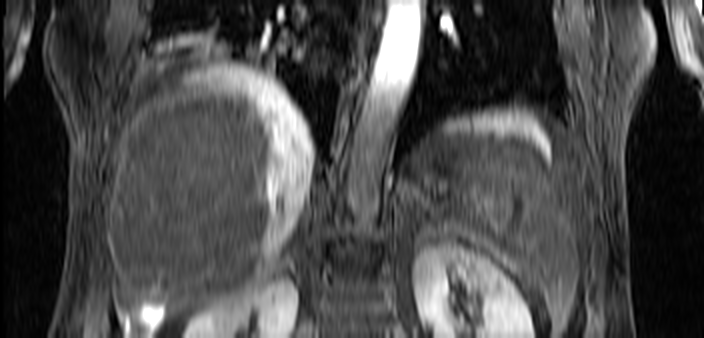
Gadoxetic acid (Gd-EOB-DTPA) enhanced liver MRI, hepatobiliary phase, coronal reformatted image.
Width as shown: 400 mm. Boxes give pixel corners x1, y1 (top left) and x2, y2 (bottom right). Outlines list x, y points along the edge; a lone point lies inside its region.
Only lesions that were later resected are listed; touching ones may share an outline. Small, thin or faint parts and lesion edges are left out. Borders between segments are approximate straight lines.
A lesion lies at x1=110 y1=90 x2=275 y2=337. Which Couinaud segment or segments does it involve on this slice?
Segment V with extension into segment VIII.
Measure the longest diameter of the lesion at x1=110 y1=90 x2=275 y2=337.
About 154 mm.
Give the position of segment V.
Outline 118,180 257,180 257,273 240,284 217,289 214,295 203,295 186,305 169,305 151,337 122,337 126,323 112,304 116,265 106,236 108,202 114,199.
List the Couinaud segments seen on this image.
Segments II, V, VI, VII and VIII.
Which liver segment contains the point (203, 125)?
Segment VIII.